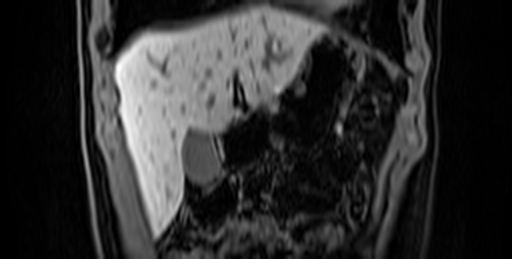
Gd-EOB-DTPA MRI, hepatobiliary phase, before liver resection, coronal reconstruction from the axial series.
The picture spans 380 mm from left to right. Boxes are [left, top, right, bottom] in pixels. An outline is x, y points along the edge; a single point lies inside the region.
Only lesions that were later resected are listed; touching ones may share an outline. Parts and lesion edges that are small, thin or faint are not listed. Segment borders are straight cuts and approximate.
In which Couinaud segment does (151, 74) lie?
Segment VIII (right anterior section, superior).
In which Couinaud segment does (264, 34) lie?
Segment II (left lateral section, superior).
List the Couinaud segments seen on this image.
Segments II, III, IV, V and VIII.
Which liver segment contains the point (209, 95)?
Segment IV (left medial section).
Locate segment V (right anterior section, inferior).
[120, 109, 187, 234].